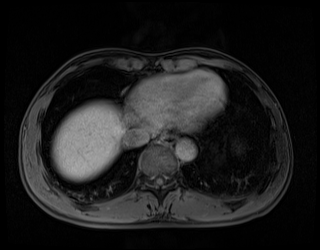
Preoperative liver MRI, hepatobiliary phase (gadoxetate), axial slice.
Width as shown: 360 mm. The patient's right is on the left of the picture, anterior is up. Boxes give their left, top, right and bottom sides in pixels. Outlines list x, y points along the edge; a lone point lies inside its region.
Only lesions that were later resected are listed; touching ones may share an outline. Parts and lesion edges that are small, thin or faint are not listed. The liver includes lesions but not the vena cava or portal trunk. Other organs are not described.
{"liver": "left=53, top=103, right=122, bottom=179"}
No lesion that was later resected is cut by this slice.